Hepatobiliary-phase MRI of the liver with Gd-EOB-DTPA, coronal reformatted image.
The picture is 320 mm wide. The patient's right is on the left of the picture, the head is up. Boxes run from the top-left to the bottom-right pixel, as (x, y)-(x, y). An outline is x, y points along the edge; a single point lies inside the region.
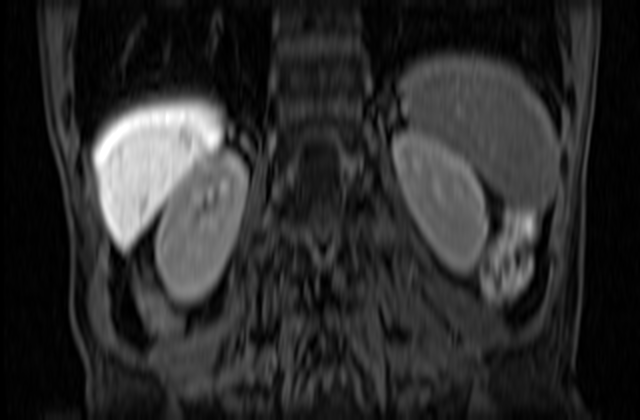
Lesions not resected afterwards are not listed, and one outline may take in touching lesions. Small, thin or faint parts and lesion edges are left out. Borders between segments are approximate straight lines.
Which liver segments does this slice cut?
Segments 6 and 7.
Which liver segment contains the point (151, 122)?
Segment 7.
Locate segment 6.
Outline (100, 139) (221, 139) (223, 145) (193, 162) (183, 180) (159, 204) (149, 229) (139, 232) (130, 251) (123, 251) (116, 239) (108, 236) (108, 225) (100, 215) (100, 183) (90, 159) (94, 141).
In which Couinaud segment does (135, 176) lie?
Segment 6.